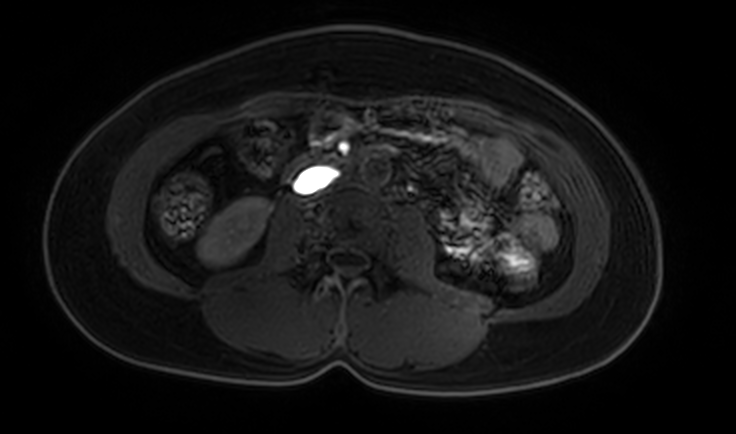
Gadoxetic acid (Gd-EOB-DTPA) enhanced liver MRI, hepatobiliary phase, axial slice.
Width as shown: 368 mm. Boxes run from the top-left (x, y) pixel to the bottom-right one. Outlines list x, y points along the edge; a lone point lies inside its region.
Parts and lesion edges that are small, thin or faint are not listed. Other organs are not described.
{"right paraspinal muscle group (erector spinae)": "outline 268,278 289,278 297,284 298,292 312,296 322,292 337,296 335,327 325,349 305,357 256,351 253,347 236,349 208,327 202,315 206,302", "left paraspinal muscle group (erector spinae)": "outline 400,292 447,300 473,310 483,320 483,337 463,357 437,369 416,369 409,363 378,367 366,361 352,341 348,304 358,294 369,294 381,304"}